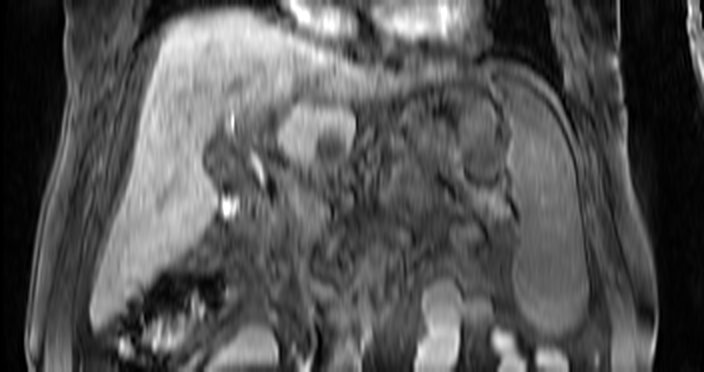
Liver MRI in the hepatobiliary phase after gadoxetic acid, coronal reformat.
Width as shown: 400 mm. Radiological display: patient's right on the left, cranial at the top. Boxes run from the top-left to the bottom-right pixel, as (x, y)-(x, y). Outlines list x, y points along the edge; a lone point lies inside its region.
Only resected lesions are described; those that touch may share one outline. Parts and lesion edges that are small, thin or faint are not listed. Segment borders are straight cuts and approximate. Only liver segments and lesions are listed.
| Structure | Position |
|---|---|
| segment 1 | (316, 136) |
| segment 2 | (330, 79) |
| segment 4 | (267, 85) |
| segment 5 | (169, 199) |
| segment 8 | (200, 61) |
| liver lesion | (314, 128)-(347, 168); in segment 1; measuring 27 mm on this slice; hypointense to the surrounding liver |